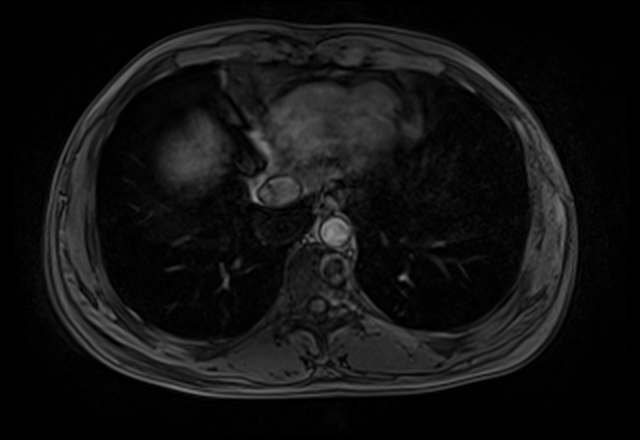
Liver MRI in the hepatobiliary phase after gadoxetic acid, transverse slice.
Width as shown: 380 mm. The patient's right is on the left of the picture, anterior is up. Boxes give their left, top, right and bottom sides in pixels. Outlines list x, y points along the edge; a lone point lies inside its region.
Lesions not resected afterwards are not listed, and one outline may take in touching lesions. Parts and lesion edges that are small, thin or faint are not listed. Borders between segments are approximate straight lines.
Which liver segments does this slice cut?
Segment VIII.
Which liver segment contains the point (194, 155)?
Segment VIII.
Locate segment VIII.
Outline (194, 120) (205, 120) (221, 140) (217, 171) (207, 181) (199, 183) (178, 181) (170, 177) (164, 167) (168, 142).